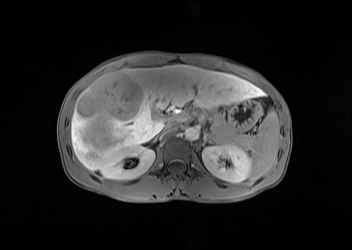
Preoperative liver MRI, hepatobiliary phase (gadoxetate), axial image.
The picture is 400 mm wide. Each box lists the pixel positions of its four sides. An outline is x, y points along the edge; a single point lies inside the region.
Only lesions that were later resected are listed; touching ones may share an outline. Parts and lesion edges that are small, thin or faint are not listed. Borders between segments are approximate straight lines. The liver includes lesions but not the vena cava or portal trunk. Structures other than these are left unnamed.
Liver: outline (174, 64) (238, 76) (267, 95) (209, 109) (192, 100) (197, 90) (194, 84) (182, 106) (170, 103) (165, 109) (159, 109) (156, 107) (159, 100) (155, 99) (150, 104) (151, 117) (155, 123) (162, 121) (160, 131) (140, 145) (111, 153) (97, 168) (87, 169) (76, 155) (71, 139) (75, 104) (84, 90) (90, 89) (92, 83) (109, 72). The spleen occupies outline (271, 112) (276, 115) (276, 152) (274, 153) (272, 161) (256, 175) (253, 170) (257, 138) (260, 134) (260, 127) (262, 125) (263, 119). The right paraspinal muscle group (erector spinae) is seen at (145, 189). The left paraspinal muscle group (erector spinae) is seen at outline (186, 179) (189, 179) (191, 182) (204, 179) (215, 184) (220, 189) (243, 188) (246, 190) (233, 196) (202, 197) (199, 195) (196, 197) (191, 197) (185, 193) (182, 193) (179, 187) (180, 182) (184, 182). The lesion is seen at outline (112, 72) (120, 73) (137, 85) (144, 99) (131, 119) (120, 121) (130, 128) (125, 145) (93, 162) (85, 155) (78, 154) (75, 149) (76, 126) (83, 119) (76, 104) (97, 81), located in segment 6, partly also segment 5, measuring 107 mm on this slice.